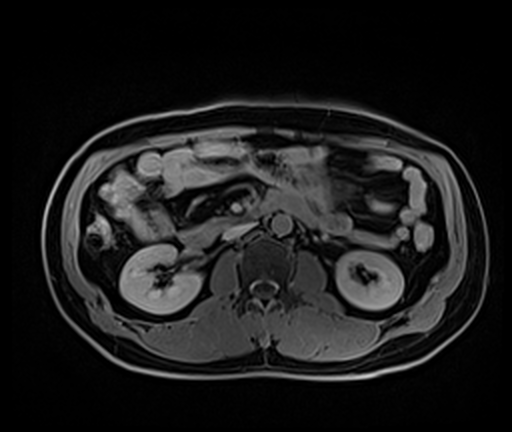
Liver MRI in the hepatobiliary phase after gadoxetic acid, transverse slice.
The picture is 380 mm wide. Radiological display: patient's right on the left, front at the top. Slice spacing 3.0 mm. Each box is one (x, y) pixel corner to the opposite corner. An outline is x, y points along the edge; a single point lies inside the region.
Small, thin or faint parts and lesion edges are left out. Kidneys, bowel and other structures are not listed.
On this slice:
- Right paraspinal muscle group (erector spinae): (150, 310) to (261, 361)
- Left paraspinal muscle group (erector spinae): (268, 310) to (381, 361)